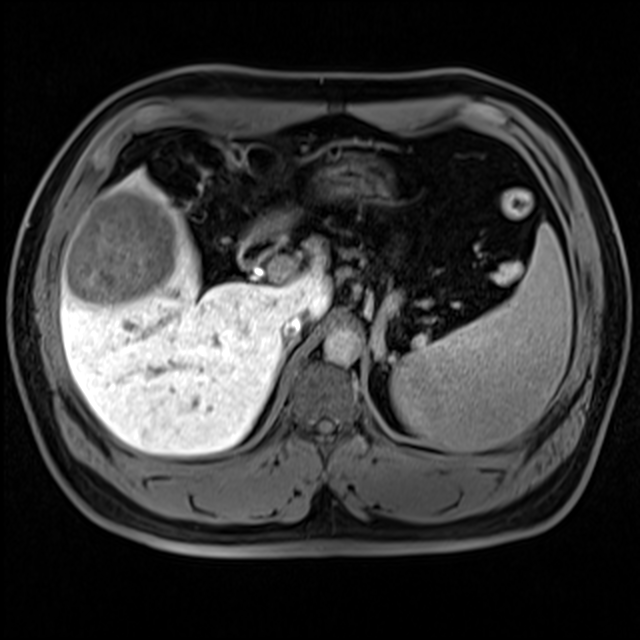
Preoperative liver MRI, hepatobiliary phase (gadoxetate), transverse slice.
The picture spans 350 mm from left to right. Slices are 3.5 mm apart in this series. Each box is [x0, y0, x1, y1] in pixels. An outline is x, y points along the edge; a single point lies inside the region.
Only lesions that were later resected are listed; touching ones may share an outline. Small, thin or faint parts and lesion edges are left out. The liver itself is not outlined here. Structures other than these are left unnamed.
On this slice:
- Spleen: outline 544,228 553,232 561,277 565,278 565,365 547,403 521,431 481,451 454,451 416,431 396,409 394,374 408,358 437,348 507,304 524,283 536,255 538,234
- Hepatic lesion: outline 132,182 157,198 173,216 179,240 175,271 159,289 127,305 86,307 74,299 66,287 68,250 94,200 118,188 127,188; longest diameter 74 mm here